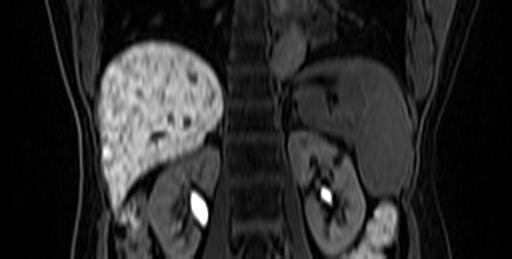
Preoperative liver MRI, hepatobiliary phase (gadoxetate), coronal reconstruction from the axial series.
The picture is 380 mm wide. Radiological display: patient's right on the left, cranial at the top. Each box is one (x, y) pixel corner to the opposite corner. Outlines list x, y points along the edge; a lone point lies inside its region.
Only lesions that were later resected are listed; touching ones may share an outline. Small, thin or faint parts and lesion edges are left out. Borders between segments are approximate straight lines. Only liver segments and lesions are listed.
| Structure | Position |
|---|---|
| S6 | outline 107,119 216,119 217,122 190,151 183,151 173,159 161,159 159,163 153,163 150,168 140,172 125,190 123,200 114,208 102,159 104,136 114,130 106,122 |
| S7 | (106, 41) to (223, 119) |
| S8 | outline 107,70 105,81 115,83 121,101 115,113 105,119 102,113 102,79 |
This slice passes through no resected lesion.